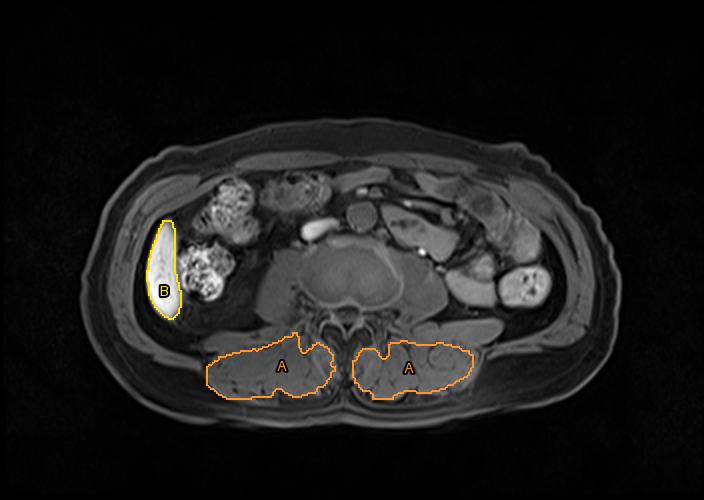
Liver MRI in the hepatobiliary phase after gadoxetic acid, transverse slice, with regions outlined and lettered.
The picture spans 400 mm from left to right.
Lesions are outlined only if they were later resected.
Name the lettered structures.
A: paraspinal muscle group (erector spinae)
B: liver